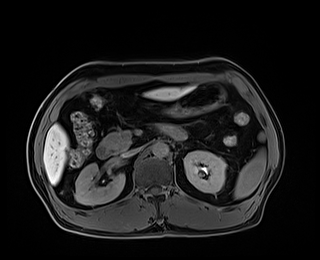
Gadoxetic acid (Gd-EOB-DTPA) enhanced liver MRI, hepatobiliary phase, axial image.
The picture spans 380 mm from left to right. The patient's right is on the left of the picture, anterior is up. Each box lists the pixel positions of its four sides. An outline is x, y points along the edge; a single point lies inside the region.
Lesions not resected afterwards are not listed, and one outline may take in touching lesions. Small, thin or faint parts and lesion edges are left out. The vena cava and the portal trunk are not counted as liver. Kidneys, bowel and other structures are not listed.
On this slice:
- Liver: left=44, top=123, right=69, bottom=185 and left=143, top=86, right=194, bottom=99
- Spleen: outline (261, 153) (264, 154) (263, 168) (260, 178) (257, 181) (255, 187) (254, 187) (250, 192) (246, 194) (245, 196) (235, 196) (234, 190) (235, 185) (237, 184) (239, 174) (241, 173) (244, 167) (245, 167) (254, 157) (256, 157)
- Right paraspinal musculature: left=76, top=200, right=153, bottom=230
- Left paraspinal musculature: left=159, top=195, right=250, bottom=227